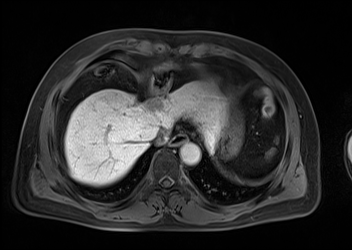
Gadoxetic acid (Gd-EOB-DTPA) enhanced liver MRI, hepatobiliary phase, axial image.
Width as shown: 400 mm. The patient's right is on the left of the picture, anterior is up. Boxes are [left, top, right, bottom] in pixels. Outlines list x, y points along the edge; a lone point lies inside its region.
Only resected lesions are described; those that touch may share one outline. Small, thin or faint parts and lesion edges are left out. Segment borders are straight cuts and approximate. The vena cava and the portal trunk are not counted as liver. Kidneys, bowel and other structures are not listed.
The liver is seen at outline 196,80 211,82 227,102 225,128 215,143 214,155 209,155 201,125 180,113 168,128 162,124 158,127 148,147 120,178 93,185 72,176 65,158 64,134 71,114 86,97 103,89 116,89 137,103 153,97 165,100. The focal liver lesion lies at outline 153,97 159,97 160,98 160,99 163,103 163,107 162,108 162,109 158,110 155,112 152,112 148,109 146,104 148,102 148,101, lying in segment IV, measuring 21 mm on this slice, hypointense to the surrounding liver.